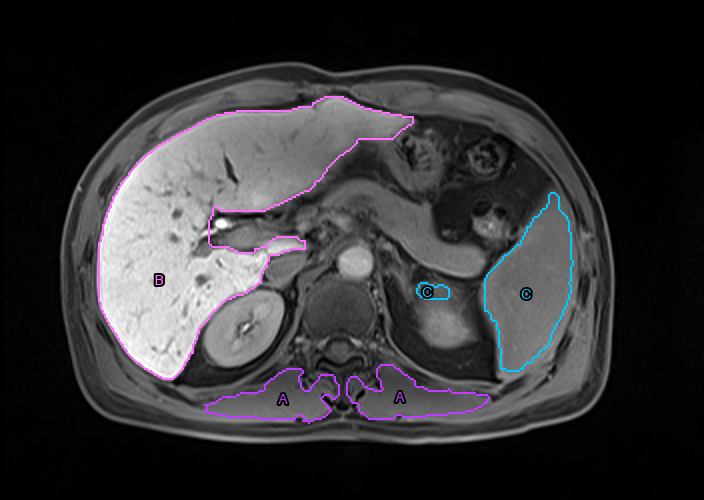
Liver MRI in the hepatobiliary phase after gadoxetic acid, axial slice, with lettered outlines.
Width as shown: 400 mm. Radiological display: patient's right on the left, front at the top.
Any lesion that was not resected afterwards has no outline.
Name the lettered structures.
A: back muscle group (paraspinal)
B: liver
C: spleen